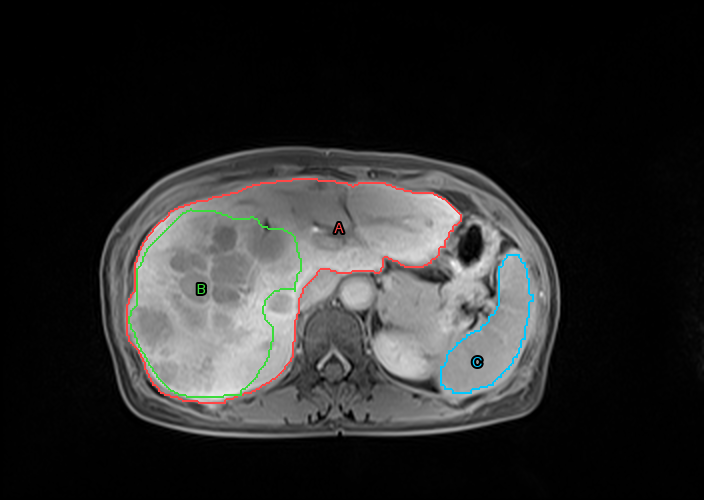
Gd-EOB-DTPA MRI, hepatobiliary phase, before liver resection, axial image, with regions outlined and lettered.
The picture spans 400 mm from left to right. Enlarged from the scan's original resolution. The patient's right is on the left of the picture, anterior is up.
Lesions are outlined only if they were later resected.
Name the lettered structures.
A: liver
B: hepatic lesion (later resected)
C: spleen